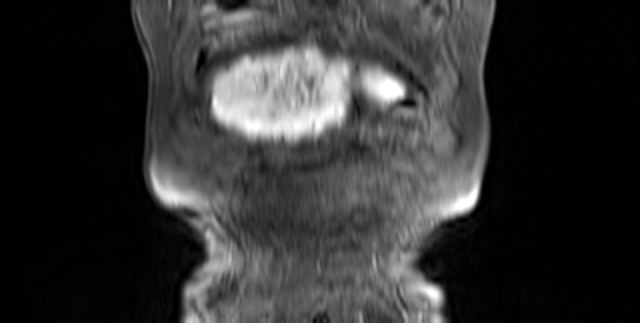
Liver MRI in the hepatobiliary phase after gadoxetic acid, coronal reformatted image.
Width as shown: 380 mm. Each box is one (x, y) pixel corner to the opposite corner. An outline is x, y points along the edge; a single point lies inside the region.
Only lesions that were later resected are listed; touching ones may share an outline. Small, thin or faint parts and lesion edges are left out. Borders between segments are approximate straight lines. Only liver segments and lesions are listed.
On this slice:
- Segment II (left lateral section, superior): outline 293,45 314,45 327,61 347,61 351,71 349,84 285,85 284,51 291,50 and outline 362,71 383,71 383,74 385,76 390,76 393,81 397,82 397,84 396,85 363,85 360,79
- Segment III (left lateral section, inferior): outline 283,85 345,86 345,114 336,125 325,125 316,135 297,135 294,140 289,140 286,135 247,135 234,125 225,125 216,115 217,111 238,109 241,86 and outline 368,86 395,86 397,91 406,91 407,94 401,95 398,100 377,100
- Segment IV (left medial section): outline 282,51 282,85 241,85 237,92 237,109 217,110 214,114 212,82 220,71 228,71 244,56 249,56 252,61 254,56 280,56